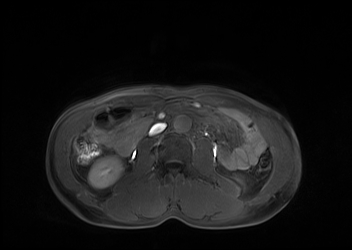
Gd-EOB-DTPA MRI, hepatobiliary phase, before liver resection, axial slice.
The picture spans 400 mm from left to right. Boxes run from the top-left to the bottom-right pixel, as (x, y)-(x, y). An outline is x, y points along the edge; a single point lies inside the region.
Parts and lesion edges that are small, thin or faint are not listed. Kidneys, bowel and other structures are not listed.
Right paraspinal muscle group: (149, 199). The left paraspinal muscle group is seen at (196, 200).